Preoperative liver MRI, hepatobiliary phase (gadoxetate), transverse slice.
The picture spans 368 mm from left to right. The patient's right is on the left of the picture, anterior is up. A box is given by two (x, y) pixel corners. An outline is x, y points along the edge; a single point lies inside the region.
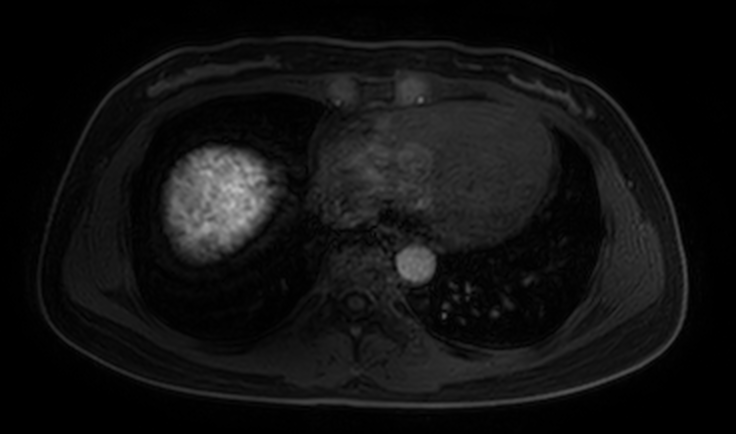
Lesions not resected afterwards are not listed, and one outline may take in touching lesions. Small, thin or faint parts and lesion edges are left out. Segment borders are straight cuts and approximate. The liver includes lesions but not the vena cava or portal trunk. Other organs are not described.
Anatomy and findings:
- Liver: outline (218, 146) (257, 154) (269, 170) (275, 195) (267, 215) (239, 247) (219, 257) (190, 255) (174, 245) (166, 213) (166, 188) (186, 156)
No lesion that was later resected is cut by this slice.